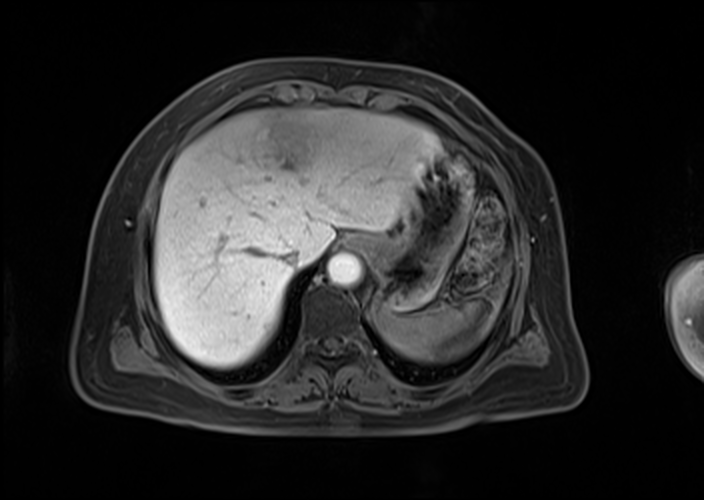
Liver MRI in the hepatobiliary phase after gadoxetic acid, transverse slice.
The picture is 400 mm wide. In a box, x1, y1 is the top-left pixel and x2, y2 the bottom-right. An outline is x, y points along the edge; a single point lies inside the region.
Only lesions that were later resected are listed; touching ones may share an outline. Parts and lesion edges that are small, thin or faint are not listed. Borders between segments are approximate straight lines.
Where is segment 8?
Outline 178,156 289,232 287,241 291,251 172,251 171,255 156,255 154,232 158,227 160,200.
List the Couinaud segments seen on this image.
Segments 1, 2, 4, 7 and 8.
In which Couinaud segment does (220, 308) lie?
Segment 7.
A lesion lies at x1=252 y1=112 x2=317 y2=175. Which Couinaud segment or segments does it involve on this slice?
Segment 4 with extension into segment 2.
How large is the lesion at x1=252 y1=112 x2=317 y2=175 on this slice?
About 39 mm.
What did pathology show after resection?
Hepatocellular carcinoma.